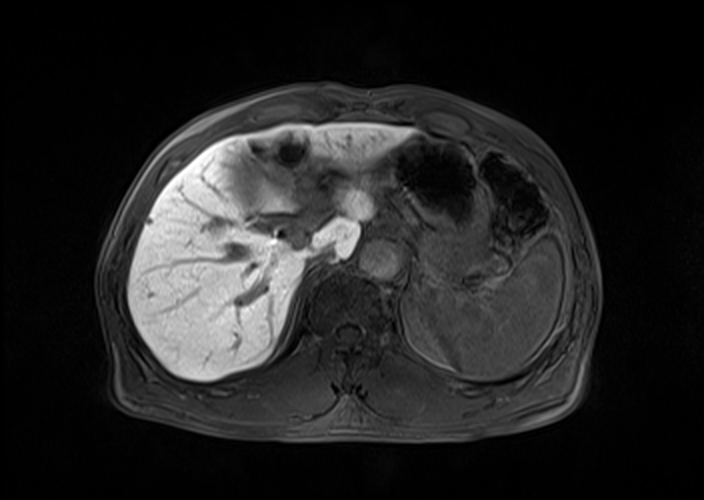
Gd-EOB-DTPA MRI, hepatobiliary phase, before liver resection, axial slice.
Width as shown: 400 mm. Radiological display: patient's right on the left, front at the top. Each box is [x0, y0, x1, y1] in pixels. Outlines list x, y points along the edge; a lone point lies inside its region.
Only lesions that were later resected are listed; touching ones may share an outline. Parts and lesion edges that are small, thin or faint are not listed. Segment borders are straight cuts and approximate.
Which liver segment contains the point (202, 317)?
Segment 7.
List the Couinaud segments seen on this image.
Segments 1, 3, 4, 7 and 8.
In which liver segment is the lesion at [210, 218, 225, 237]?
Segment 8.
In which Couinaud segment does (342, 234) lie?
Segment 1.
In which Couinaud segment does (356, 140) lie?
Segment 3.